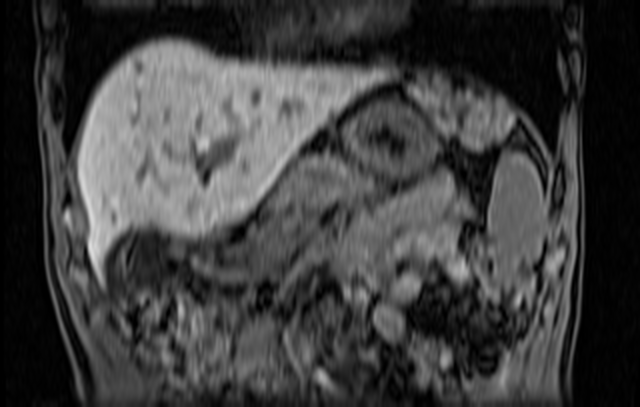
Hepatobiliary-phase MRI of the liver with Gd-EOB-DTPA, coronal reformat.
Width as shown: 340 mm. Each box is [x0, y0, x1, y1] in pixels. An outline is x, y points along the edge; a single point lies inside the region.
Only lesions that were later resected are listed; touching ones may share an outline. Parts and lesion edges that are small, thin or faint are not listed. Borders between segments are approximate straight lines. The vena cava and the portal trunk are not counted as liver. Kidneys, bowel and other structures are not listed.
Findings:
- Liver: outline 149,40 188,40 191,45 202,45 211,57 248,62 251,68 390,68 399,77 392,84 363,89 334,118 319,123 287,159 289,168 275,176 267,196 241,219 231,219 228,225 203,225 200,231 127,225 103,255 103,293 92,269 90,221 76,154 102,80 129,51
- Spleen: [490, 158, 541, 265]
This slice passes through no resected lesion.